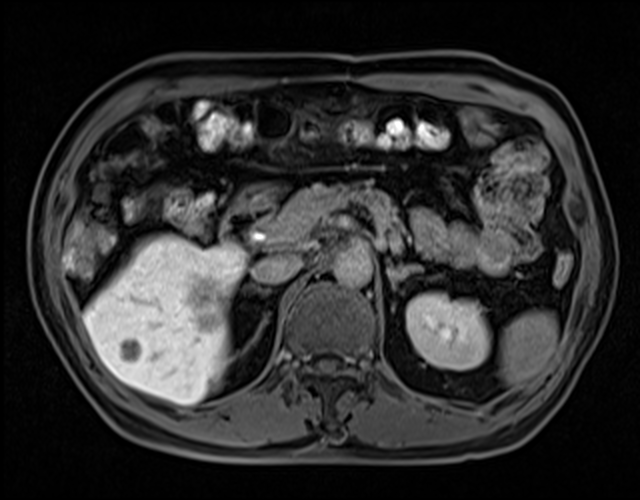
Liver MRI in the hepatobiliary phase after gadoxetic acid, axial image.
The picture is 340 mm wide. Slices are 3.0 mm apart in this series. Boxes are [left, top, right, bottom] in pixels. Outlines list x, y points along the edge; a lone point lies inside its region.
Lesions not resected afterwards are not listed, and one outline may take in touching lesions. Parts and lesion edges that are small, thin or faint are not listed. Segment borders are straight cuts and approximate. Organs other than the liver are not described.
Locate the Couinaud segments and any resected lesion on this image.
Segment V (right anterior section, inferior) is seen at (168, 254). Segment VI (right posterior section, inferior) lies at (171, 337). Lesion 1 occupies [118, 336, 141, 363], lying in segment VI, 15 mm across on this slice, hypointense relative to the liver. Lesion 2 lies at [186, 276, 221, 335], in segment VI, measuring 33 mm on this slice, hypointense relative to the liver. Lesion 3 occupies [206, 376, 221, 395], lying in segment VI, longest diameter 11 mm here, hypointense to the surrounding liver.